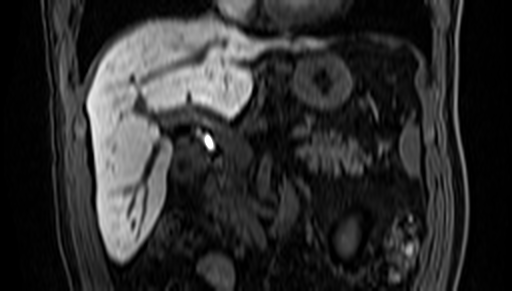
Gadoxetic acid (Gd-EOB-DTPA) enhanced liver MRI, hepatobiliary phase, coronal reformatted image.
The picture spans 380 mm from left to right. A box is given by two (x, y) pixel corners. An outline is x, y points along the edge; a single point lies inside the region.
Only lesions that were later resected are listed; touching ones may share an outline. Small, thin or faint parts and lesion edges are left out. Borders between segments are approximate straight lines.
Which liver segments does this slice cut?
Couinaud segments I, II, IV, V and VIII.
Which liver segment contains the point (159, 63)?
Couinaud segment VIII.
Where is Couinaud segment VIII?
Outline (161, 16) (205, 20) (205, 51) (197, 82) (201, 100) (187, 100) (184, 104) (88, 104) (98, 65) (114, 41) (139, 24) (159, 20).
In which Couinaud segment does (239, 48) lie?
Couinaud segment II.